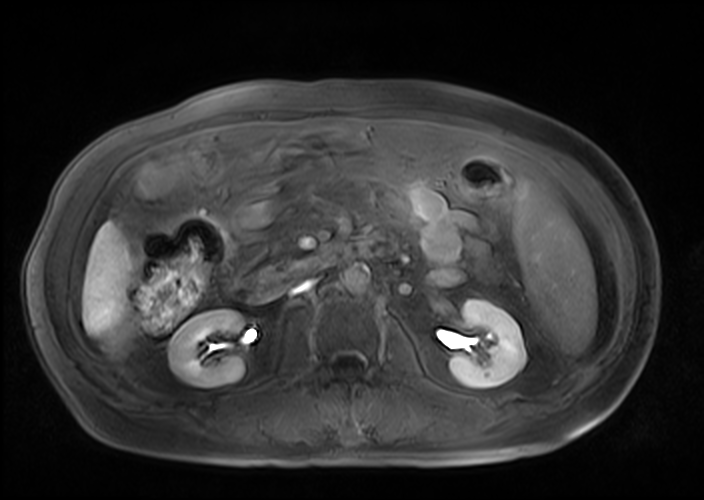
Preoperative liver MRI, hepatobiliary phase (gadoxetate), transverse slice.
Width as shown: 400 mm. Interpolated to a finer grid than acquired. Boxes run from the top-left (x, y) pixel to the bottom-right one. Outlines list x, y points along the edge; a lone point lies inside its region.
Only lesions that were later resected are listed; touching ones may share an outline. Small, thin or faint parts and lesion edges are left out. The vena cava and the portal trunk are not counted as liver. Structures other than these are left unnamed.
{"liver": "(80, 220) to (127, 337)", "spleen": "(514, 194) to (595, 351)", "right paraspinal muscle group": "(206, 388) to (341, 441)", "left paraspinal muscle group": "(400, 413)"}
No resected lesion lies on this slice.